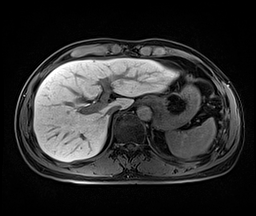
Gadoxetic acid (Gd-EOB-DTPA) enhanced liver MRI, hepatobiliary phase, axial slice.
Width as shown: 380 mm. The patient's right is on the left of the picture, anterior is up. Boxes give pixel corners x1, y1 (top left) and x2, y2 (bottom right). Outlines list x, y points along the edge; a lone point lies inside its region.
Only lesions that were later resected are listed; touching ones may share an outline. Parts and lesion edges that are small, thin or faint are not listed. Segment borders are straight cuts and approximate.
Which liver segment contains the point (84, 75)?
Segment IV (left medial section).
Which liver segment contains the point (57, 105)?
Segment V (right anterior section, inferior).
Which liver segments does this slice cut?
Segments I, II, III, IV, V and VI.
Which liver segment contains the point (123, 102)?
Segment I (caudate lobe).